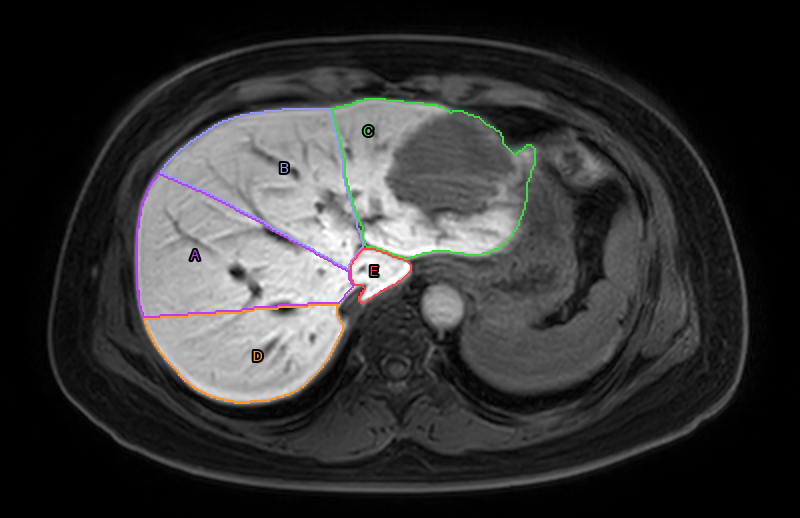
Gd-EOB-DTPA MRI, hepatobiliary phase, before liver resection, transverse slice, with regions outlined and lettered.
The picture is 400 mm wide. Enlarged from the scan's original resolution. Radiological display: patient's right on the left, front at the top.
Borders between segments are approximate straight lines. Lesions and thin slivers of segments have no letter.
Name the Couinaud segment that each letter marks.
A: S8
B: S4
C: S2
D: S7
E: S1